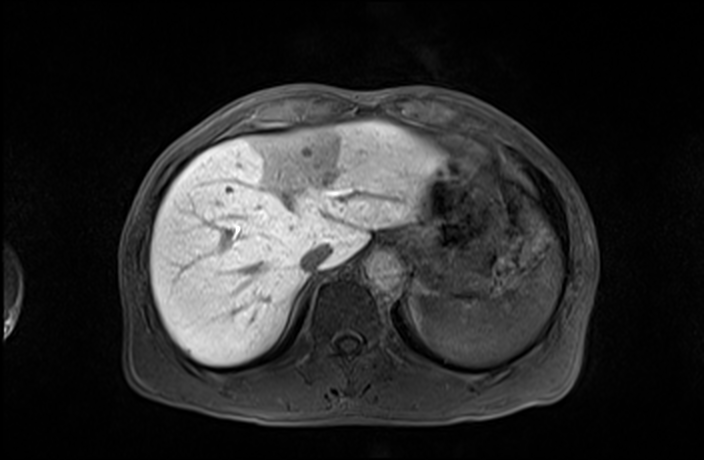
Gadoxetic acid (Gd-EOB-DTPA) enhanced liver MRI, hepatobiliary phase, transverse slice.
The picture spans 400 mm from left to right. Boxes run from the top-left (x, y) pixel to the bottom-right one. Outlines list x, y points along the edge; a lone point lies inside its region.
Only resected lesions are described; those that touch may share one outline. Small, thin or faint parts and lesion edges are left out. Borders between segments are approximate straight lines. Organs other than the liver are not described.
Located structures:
- Segment I: outline 332,220 339,220 348,226 367,232 369,239 359,251 350,255 345,261 327,269 318,269 318,264 332,253 332,248 327,243 316,245 314,236 326,222
- Segment II: (332, 120) to (445, 233)
- Segment IV: outline 310,128 331,128 333,144 335,219 326,221 315,235 308,233 242,139 242,136 273,136
- Segment VII: outline 284,264 297,264 303,272 303,281 287,304 283,323 273,343 249,361 230,363 229,367 206,365 192,357 160,321 152,297 152,290 156,288 225,278 238,272
- Segment VIII: outline 236,138 245,142 307,233 313,236 315,249 306,251 299,263 150,289 150,246 154,224 174,180 202,152
No lesion that was later resected is cut by this slice.